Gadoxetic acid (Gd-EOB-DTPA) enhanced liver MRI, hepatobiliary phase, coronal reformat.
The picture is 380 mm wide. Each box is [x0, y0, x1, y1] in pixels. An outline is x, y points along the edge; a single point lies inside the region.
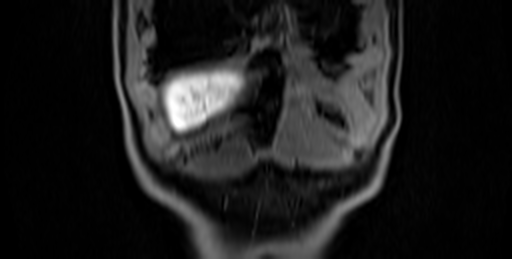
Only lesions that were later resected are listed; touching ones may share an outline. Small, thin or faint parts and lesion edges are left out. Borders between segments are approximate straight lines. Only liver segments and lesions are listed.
Segment III: outline 219,77 242,77 245,83 227,108 223,108 221,112 209,112 206,116 206,98. Segment IV is seen at outline 183,73 219,73 219,76 205,98 203,120 199,124 189,124 187,128 176,128 168,116 164,94 170,82.
No lesion that was later resected is cut by this slice.